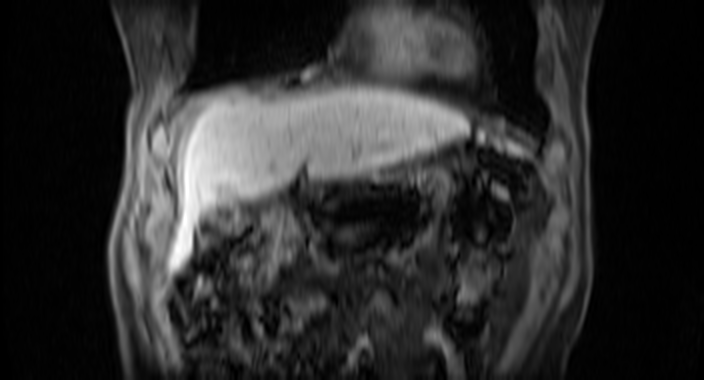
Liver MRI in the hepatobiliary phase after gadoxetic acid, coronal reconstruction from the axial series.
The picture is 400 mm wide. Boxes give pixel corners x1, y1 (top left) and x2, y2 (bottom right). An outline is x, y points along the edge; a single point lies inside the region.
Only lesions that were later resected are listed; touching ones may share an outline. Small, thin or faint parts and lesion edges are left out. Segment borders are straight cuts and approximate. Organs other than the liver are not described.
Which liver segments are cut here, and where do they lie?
S2: outline 394,90 408,90 411,95 426,95 443,106 453,106 465,117 467,130 449,141 340,141 383,116 392,116. S3 is seen at outline 321,142 435,143 435,146 415,152 412,157 401,157 398,163 386,163 384,168 363,173 361,178 310,178 308,164 312,162 312,149 318,148. S4 is seen at outline 359,84 393,90 393,114 339,141 321,141 311,149 311,162 302,163 278,189 252,200 233,194 212,204 206,138 192,136 211,95 240,90 272,100 275,95 356,90. S5 occupies outline 188,153 205,153 205,156 211,159 211,204 197,212 191,228 191,246 187,257 173,268 170,259 182,220 184,170.
No resected lesion lies on this slice.